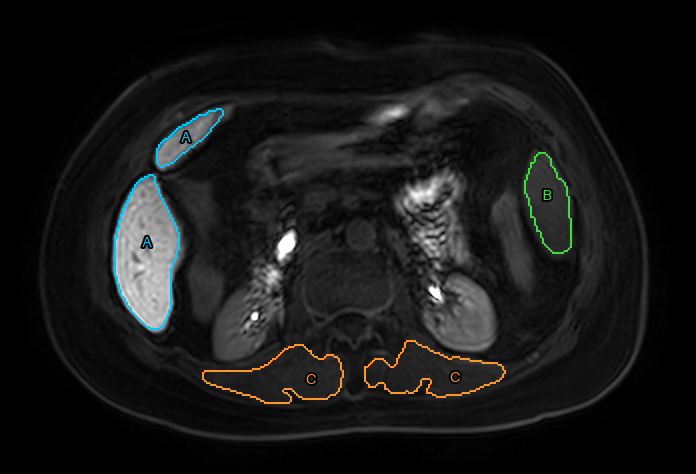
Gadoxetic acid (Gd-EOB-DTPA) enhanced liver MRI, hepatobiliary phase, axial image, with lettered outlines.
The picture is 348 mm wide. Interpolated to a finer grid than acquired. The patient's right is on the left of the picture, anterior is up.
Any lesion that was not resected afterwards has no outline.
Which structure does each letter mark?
A: liver
B: spleen
C: paraspinal muscle group